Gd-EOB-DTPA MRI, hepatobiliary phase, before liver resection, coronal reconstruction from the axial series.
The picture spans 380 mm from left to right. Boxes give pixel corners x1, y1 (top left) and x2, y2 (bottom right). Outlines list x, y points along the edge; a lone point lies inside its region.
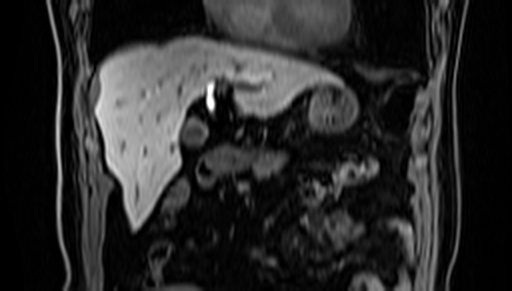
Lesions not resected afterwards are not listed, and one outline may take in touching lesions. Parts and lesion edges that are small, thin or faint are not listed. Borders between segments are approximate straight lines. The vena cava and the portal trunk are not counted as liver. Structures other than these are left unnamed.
The liver is seen at outline 181,36 281,53 319,65 337,79 309,84 271,116 245,112 236,99 238,86 232,80 215,80 185,106 177,134 179,168 134,229 126,213 122,183 106,160 104,134 96,116 100,69 106,57 127,44 143,40 165,44.